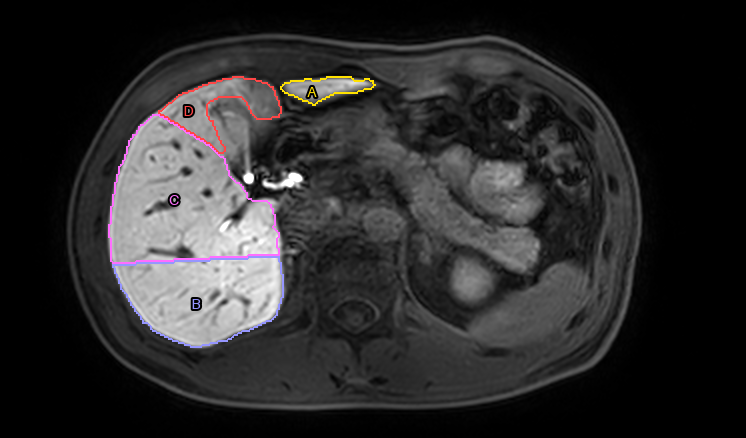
Preoperative liver MRI, hepatobiliary phase (gadoxetate), axial slice, with lettered outlines.
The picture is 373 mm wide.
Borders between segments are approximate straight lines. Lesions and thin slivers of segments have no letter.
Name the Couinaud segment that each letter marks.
A: S3
B: S6
C: S5
D: S4